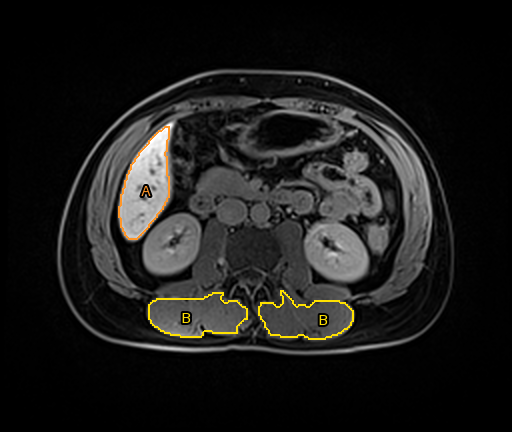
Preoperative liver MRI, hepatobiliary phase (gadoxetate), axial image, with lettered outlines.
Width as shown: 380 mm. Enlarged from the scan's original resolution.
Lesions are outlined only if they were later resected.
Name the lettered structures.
A: liver
B: paraspinal muscle group